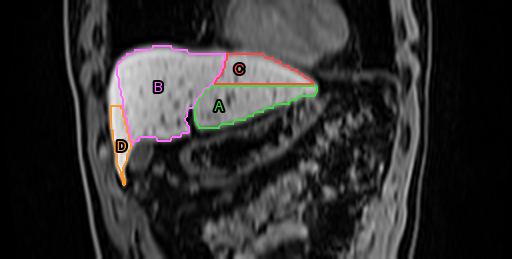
Gadoxetic acid (Gd-EOB-DTPA) enhanced liver MRI, hepatobiliary phase, coronal reformatted image, with regions outlined and lettered.
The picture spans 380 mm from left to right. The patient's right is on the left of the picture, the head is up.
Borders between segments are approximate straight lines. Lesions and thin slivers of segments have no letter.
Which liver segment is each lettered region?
A: S3
B: S4
C: S2
D: S5